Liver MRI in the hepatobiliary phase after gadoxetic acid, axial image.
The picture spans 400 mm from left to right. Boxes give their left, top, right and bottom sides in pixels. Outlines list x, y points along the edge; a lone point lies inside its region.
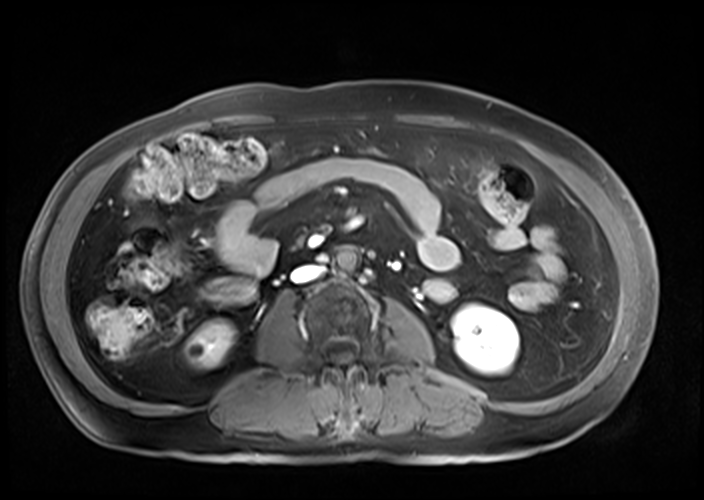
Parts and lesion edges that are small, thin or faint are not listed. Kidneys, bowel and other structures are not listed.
{"right back muscle group (paraspinal)": "outline (282, 374) (288, 382) (311, 376) (312, 390) (335, 388) (335, 403) (329, 410) (333, 413) (317, 424) (315, 433) (232, 431) (212, 421) (212, 410) (230, 396) (251, 392) (256, 384) (277, 380)", "left back muscle group (paraspinal)": "outline (392, 374) (415, 374) (432, 386) (453, 390) (481, 410) (479, 423) (455, 435) (434, 435) (428, 431) (425, 421) (416, 421) (399, 431) (378, 431) (377, 425) (364, 419) (356, 390) (358, 386) (383, 386)"}